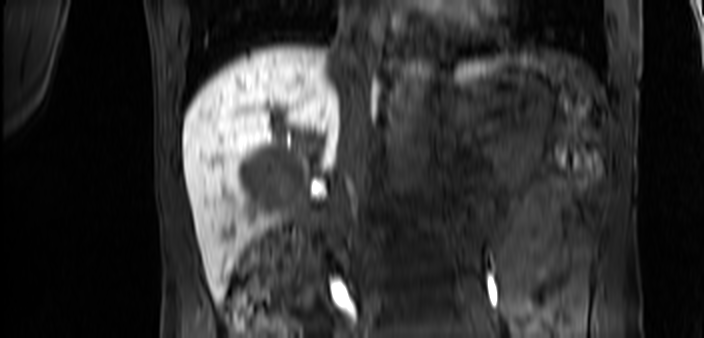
Gadoxetic acid (Gd-EOB-DTPA) enhanced liver MRI, hepatobiliary phase, coronal reformatted image.
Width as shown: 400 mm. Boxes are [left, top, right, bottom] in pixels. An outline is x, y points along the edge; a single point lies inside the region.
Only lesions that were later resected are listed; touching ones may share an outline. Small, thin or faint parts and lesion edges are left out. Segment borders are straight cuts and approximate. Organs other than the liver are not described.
{"segment I": "[370, 74, 379, 120]", "segment II": "[456, 58, 501, 83]", "segment V": "[182, 127, 337, 300]", "segment VIII": "[184, 42, 339, 126]", "lesion": "[236, 143, 307, 216]; lying in segment V; 46 mm across on this slice; darker than the surrounding parenchyma"}